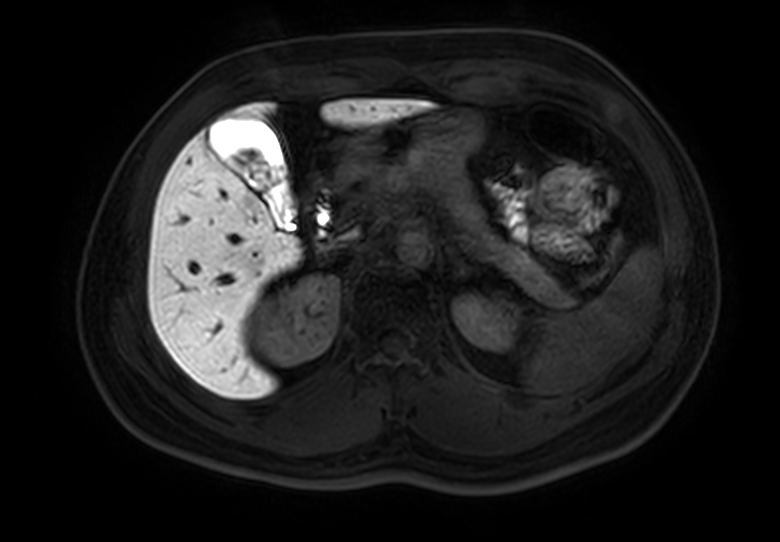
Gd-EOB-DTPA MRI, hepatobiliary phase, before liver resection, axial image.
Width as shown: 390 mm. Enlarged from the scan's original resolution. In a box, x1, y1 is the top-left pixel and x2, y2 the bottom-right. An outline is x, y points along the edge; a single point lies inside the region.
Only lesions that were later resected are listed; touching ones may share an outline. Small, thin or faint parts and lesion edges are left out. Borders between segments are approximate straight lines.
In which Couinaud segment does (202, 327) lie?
Segment VI.
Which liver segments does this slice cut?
Segments III, V and VI.
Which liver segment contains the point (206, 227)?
Segment V.
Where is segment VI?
Outline 280,268 289,269 276,273 249,306 245,347 262,368 283,382 283,387 273,395 262,395 253,401 234,401 204,391 162,349 162,342 152,329 146,292.
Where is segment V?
Outline 190,136 201,140 211,157 259,204 271,231 287,234 297,244 299,265 146,291 148,244 164,178.